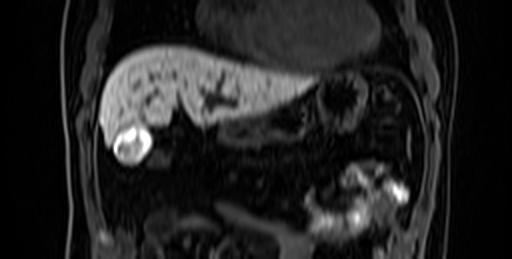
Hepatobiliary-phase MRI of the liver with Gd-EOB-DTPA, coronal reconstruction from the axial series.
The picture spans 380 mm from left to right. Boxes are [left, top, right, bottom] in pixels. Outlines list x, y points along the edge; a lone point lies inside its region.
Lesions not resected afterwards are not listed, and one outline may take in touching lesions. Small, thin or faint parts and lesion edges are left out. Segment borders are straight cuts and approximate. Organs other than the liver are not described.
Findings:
- Segment II: outline 196,49 201,53 209,53 211,57 219,57 221,61 257,65 259,69 283,69 285,73 308,73 315,79 298,96 188,96 194,79
- Segment III: outline 187,97 203,97 204,105 217,105 220,97 291,97 291,99 285,100 283,104 277,104 269,112 263,112 261,116 245,116 243,120 215,120 213,124 196,124 184,104
- Segment IV: outline 154,45 183,45 185,49 195,49 189,91 183,104 180,101 175,106 167,124 124,124 116,112 116,94 108,78 120,61 138,49 152,49
- Segment V: outline 100,113 118,113 119,120 123,122 123,128 119,128 117,130 113,140 110,141 108,145 104,140 104,130 100,124
- Segment VIII: outline 107,81 109,82 109,87 115,94 115,104 117,106 115,112 100,112 102,94 106,87
No lesion that was later resected is cut by this slice.